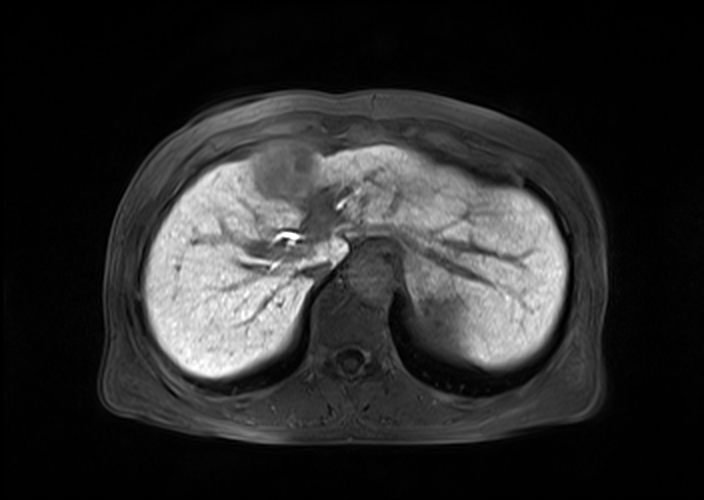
Preoperative liver MRI, hepatobiliary phase (gadoxetate), transverse slice.
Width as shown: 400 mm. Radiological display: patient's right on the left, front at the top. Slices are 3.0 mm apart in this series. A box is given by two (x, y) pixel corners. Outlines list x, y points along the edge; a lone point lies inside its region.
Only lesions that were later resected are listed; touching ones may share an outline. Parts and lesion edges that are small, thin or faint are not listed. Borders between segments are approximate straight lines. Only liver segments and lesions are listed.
{"Couinaud segment I": "(332, 250)", "Couinaud segment II": "(487, 263)", "Couinaud segment IV": "(283, 173)", "Couinaud segment VII": "(215, 324)", "Couinaud segment VIII": "(220, 225)", "focal liver lesion": "(252, 144)-(323, 205); located in Couinaud segment IV; measuring 44 mm on this slice; hypointense to the surrounding liver"}